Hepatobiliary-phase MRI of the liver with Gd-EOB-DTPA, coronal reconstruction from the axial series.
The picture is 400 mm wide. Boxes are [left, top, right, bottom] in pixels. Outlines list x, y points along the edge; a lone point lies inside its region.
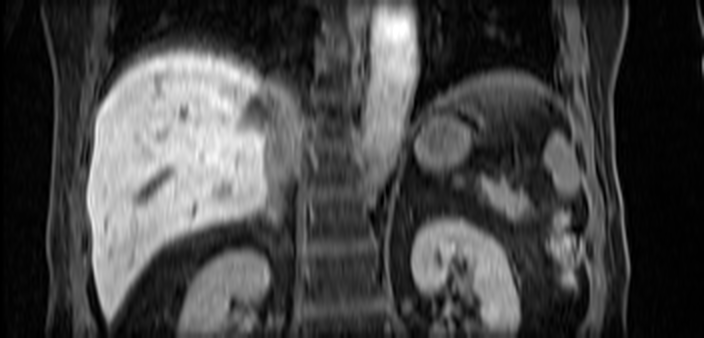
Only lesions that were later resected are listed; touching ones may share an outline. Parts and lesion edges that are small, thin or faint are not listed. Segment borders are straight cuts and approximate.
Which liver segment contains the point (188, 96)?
Segment VIII.
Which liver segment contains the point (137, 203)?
Segment V.
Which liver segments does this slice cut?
Segments V and VIII.
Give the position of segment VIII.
Outline 177,37 216,42 261,75 263,88 255,91 259,98 253,101 253,114 267,122 262,153 92,152 96,112 110,85 133,58 157,42 174,42.
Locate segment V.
Outline 92,153 260,153 265,204 252,216 242,216 240,221 203,226 200,231 189,231 186,237 177,237 168,247 159,247 123,297 117,315 112,321 105,321 94,289 92,223 86,209.